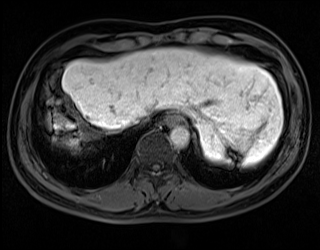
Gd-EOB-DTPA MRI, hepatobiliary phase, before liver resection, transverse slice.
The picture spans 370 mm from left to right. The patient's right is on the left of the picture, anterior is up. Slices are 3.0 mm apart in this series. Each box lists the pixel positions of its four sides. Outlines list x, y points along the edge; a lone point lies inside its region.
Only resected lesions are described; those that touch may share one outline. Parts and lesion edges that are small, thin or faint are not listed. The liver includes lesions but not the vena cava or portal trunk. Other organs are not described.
Located structures:
- Liver: left=62, top=48, right=281, bottom=165
No lesion that was later resected is cut by this slice.